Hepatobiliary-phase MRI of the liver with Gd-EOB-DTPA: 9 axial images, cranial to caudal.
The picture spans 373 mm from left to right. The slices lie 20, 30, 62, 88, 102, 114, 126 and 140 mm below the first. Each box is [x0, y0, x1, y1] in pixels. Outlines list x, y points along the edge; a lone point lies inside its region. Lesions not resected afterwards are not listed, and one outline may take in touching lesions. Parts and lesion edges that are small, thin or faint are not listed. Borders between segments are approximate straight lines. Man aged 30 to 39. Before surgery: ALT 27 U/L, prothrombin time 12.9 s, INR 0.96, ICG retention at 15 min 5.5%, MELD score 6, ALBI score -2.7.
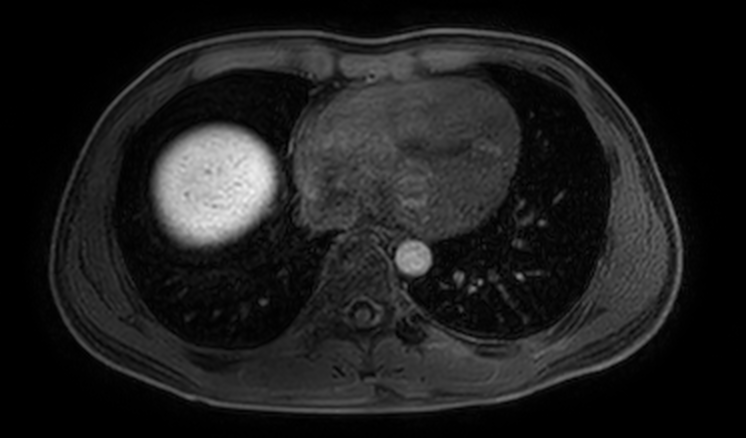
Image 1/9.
Seen here: segments IV and VIII.
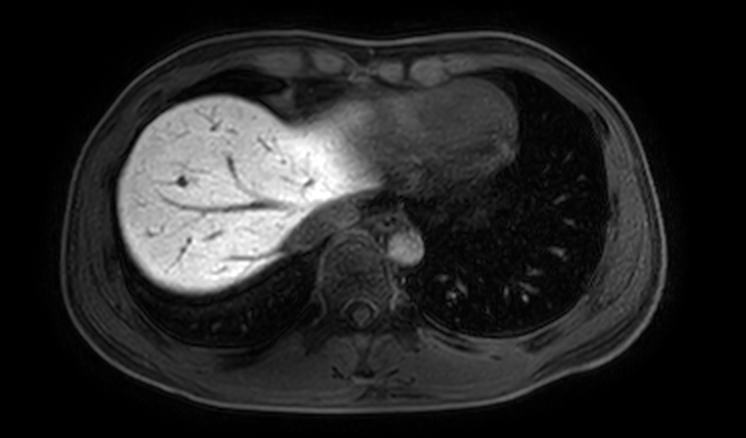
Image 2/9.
Seen here: segments II, IV, VII and VIII.
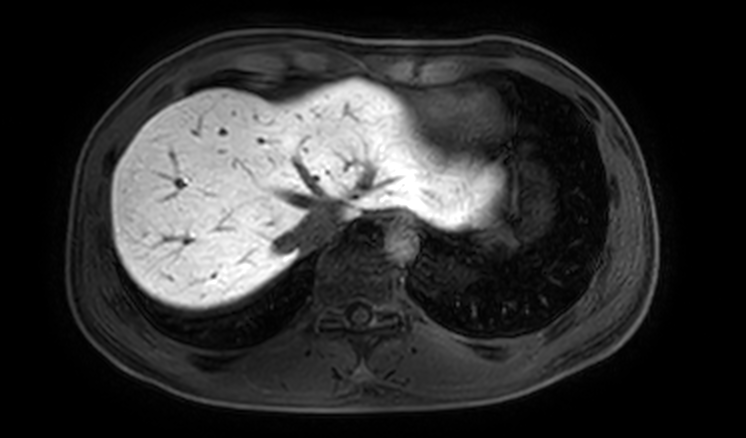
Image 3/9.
Seen here: segments II, IV, VII and VIII.
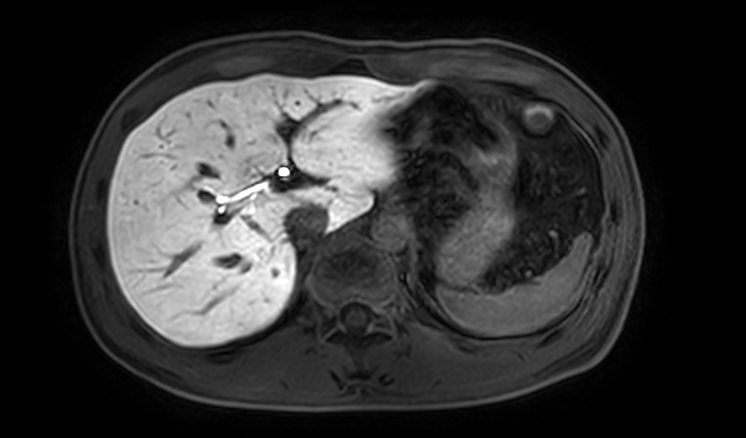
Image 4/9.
Seen here: segments I, III, IV, V and VI.
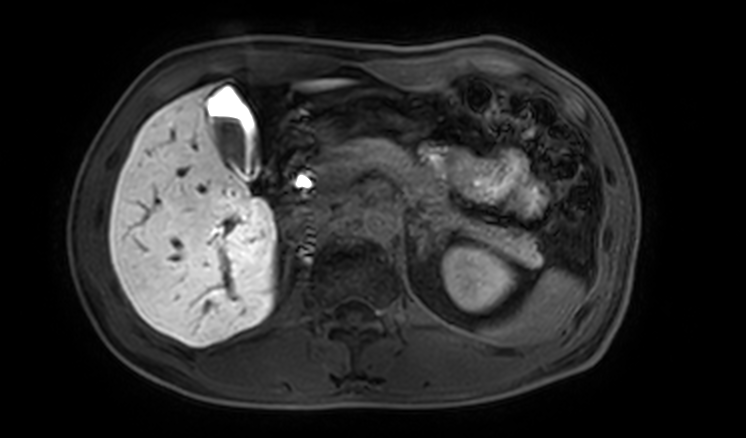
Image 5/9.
Seen here: segments IV, V and VI.
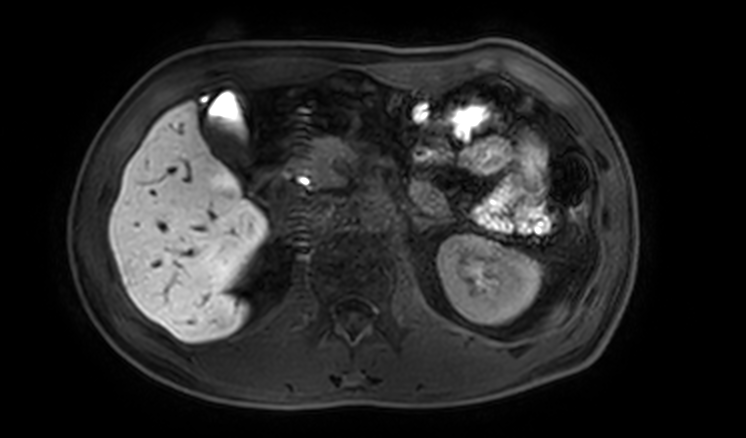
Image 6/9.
Seen here: segments IV, V and VI.
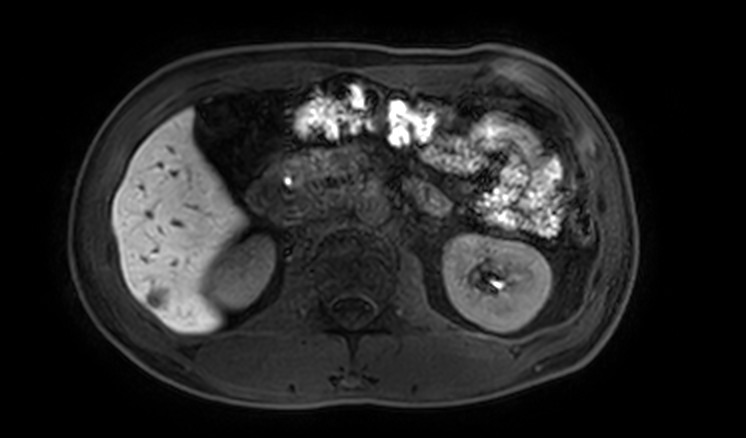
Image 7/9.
Seen here: segments IV, V and VI. Liver lesion at [146, 288, 169, 309], in segment VI, longest diameter 12 mm here, darker than the surrounding parenchyma.
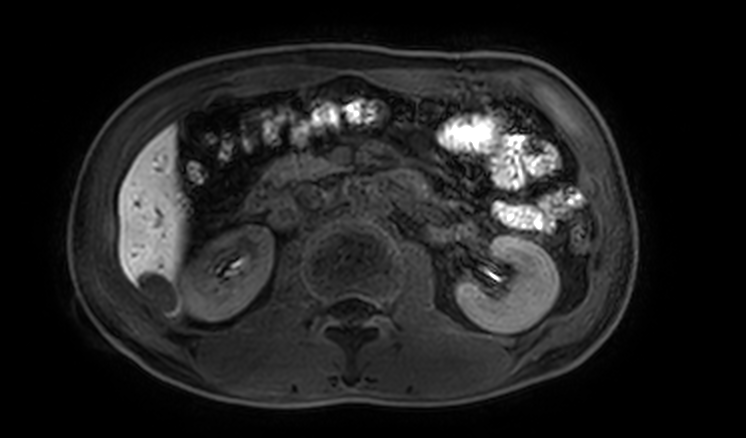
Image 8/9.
Seen here: the liver. Liver lesion at [138, 272, 177, 313], 24 mm across on this slice, hypointense relative to the liver.
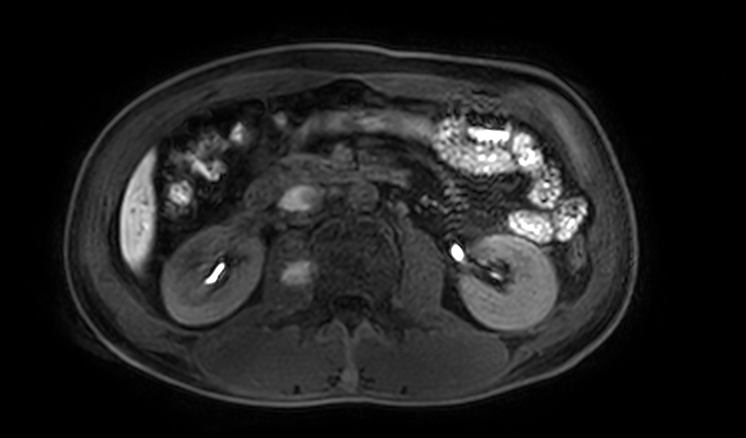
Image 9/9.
Seen here: the liver.
Summary: liver lesion, up to 26 mm across; later resected. Histology of the resected specimen: malignant liver tumor, subtype not specified. Pathology of the surrounding liver: fibrosis or cirrhosis.
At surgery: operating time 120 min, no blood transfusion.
No post-hepatectomy liver failure of grade B or C was recorded.